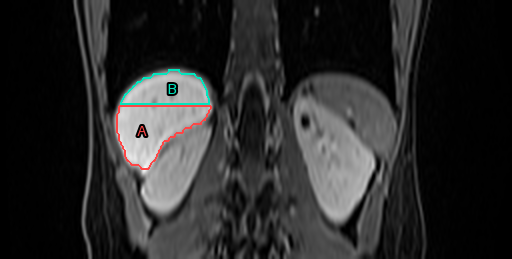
Preoperative liver MRI, hepatobiliary phase (gadoxetate), coronal reconstruction from the axial series, with regions outlined and lettered.
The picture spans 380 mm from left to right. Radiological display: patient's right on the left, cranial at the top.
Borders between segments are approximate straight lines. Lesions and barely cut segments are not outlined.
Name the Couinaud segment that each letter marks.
A: segment VI
B: segment VII